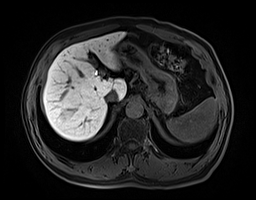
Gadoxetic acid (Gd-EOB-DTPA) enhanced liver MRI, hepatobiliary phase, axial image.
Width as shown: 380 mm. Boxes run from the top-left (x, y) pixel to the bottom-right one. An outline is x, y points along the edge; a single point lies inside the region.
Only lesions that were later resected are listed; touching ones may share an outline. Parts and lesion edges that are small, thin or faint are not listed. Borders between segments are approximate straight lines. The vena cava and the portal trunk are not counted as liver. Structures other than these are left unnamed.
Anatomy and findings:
- Liver: (43, 31) to (126, 140)
- Spleen: (167, 97) to (216, 141)